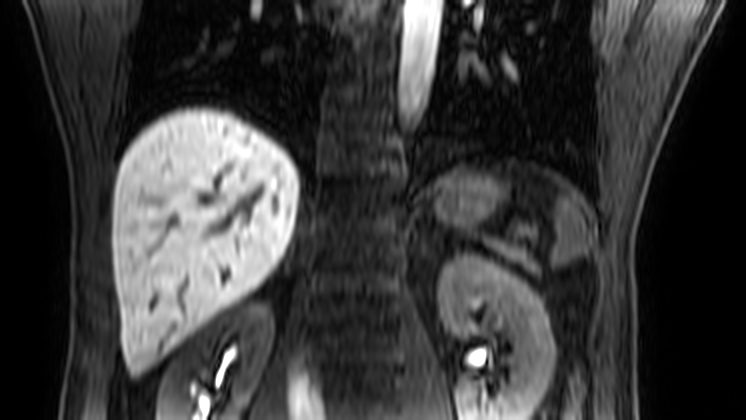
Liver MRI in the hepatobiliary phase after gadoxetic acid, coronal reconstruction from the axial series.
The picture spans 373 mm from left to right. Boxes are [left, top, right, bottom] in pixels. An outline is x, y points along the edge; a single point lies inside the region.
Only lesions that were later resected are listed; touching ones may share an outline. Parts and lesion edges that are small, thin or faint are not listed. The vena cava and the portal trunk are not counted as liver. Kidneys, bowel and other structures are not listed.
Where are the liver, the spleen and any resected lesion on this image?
The liver is seen at [112, 104, 299, 371]. Spleen: [556, 184, 589, 262].
No lesion that was later resected is cut by this slice.